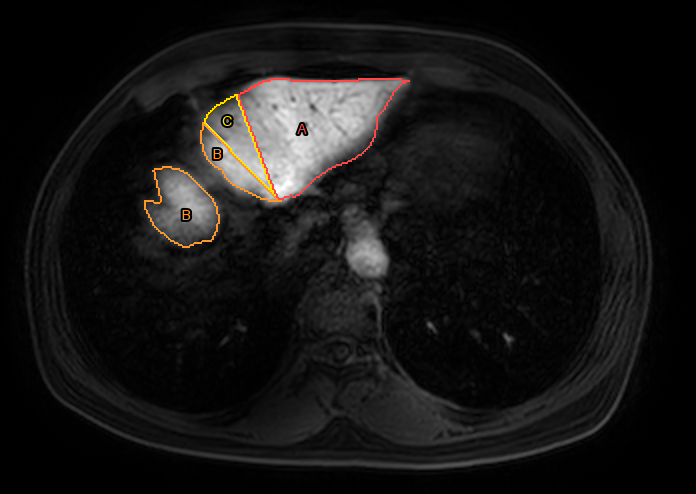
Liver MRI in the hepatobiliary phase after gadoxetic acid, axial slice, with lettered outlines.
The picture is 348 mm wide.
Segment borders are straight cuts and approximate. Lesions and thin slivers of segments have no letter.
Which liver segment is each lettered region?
A: segment II (left lateral section, superior)
B: segment VIII (right anterior section, superior)
C: segment IV (left medial section)